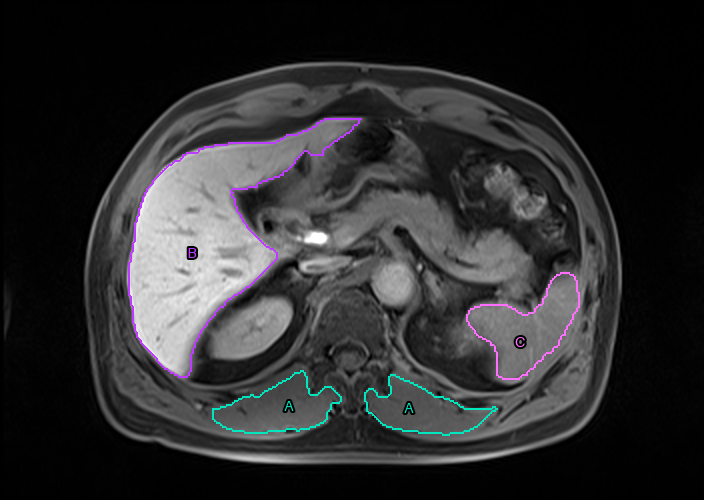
Preoperative liver MRI, hepatobiliary phase (gadoxetate), transverse slice, with lettered outlines.
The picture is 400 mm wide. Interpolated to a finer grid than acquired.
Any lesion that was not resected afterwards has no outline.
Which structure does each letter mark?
A: paraspinal muscle group (erector spinae)
B: liver
C: spleen